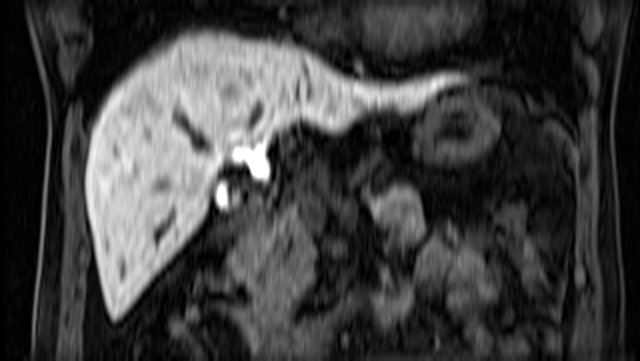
Gadoxetic acid (Gd-EOB-DTPA) enhanced liver MRI, hepatobiliary phase, coronal reformat.
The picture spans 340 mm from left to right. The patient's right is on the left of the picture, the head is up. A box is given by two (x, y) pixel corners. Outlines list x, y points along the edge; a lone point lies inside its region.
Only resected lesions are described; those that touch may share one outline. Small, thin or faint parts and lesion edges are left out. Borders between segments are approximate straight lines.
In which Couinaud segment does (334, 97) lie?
S2.
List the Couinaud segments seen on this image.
S2, S3, S4, S5 and S8.
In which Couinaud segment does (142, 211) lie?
S5.
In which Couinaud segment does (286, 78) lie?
S4.
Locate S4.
Outline (259, 45) (298, 45) (305, 56) (314, 56) (321, 68) (307, 111) (293, 119) (290, 129) (273, 134) (270, 140) (258, 140) (256, 128).